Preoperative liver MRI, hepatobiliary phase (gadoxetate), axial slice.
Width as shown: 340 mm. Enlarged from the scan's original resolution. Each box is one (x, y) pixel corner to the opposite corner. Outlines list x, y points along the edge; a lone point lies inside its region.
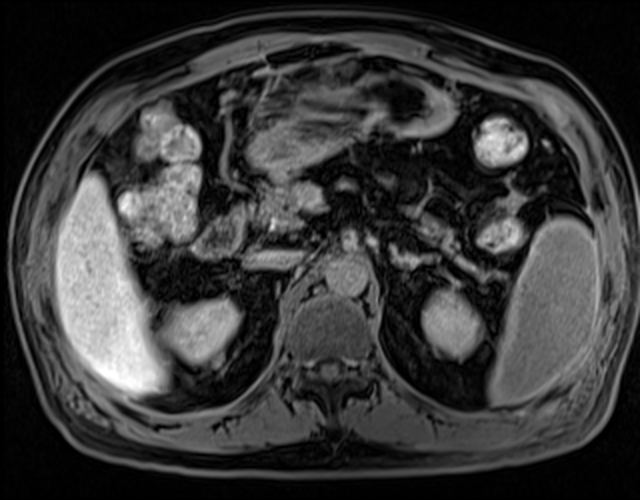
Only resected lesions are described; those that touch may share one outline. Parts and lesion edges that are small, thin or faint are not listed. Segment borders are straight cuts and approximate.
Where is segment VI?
Outline 58,272 133,282 147,296 151,304 149,331 169,362 167,395 134,395 92,369 66,333 58,299.
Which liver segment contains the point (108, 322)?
Segment VI.
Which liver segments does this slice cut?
Segments V and VI.